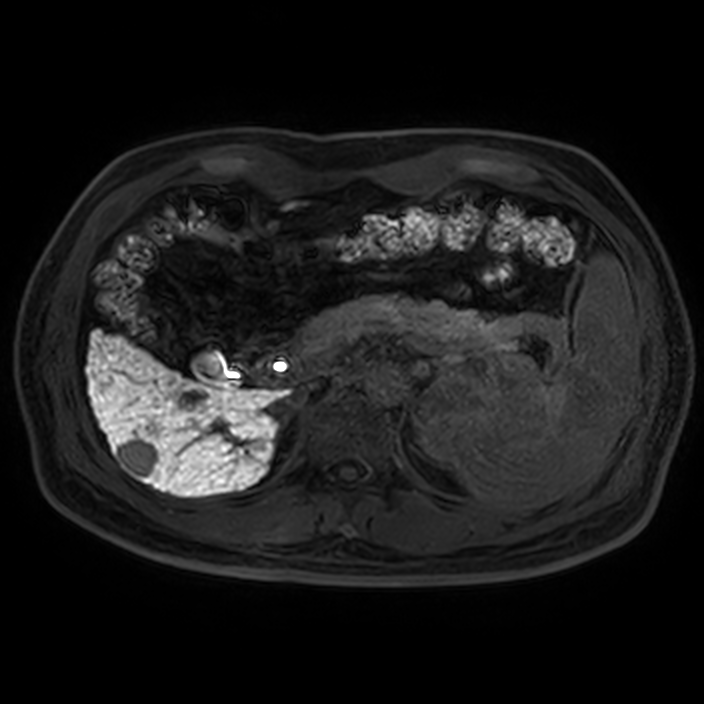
Gadoxetic acid (Gd-EOB-DTPA) enhanced liver MRI, hepatobiliary phase, transverse slice.
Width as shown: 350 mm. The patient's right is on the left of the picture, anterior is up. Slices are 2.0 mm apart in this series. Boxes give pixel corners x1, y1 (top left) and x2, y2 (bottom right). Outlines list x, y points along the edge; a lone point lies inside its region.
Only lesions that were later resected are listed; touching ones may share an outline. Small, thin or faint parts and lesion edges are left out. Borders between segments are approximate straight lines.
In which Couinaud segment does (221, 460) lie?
Segment VI.
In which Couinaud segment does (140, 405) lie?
Segment V.
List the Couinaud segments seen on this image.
Segments V and VI.